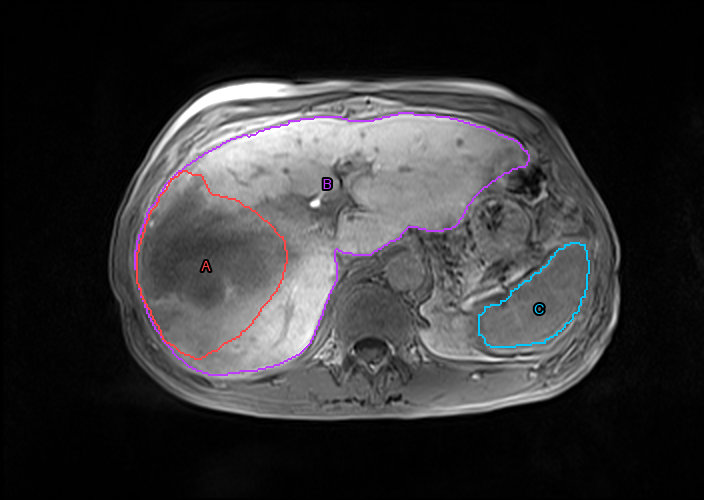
Gadoxetic acid (Gd-EOB-DTPA) enhanced liver MRI, hepatobiliary phase, axial image, with lettered outlines.
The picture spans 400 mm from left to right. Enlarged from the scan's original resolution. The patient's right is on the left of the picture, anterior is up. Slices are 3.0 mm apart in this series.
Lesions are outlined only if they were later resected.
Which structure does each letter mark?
A: liver lesion (later resected)
B: liver
C: spleen